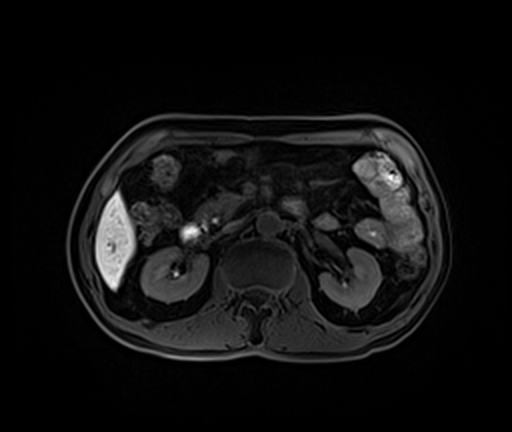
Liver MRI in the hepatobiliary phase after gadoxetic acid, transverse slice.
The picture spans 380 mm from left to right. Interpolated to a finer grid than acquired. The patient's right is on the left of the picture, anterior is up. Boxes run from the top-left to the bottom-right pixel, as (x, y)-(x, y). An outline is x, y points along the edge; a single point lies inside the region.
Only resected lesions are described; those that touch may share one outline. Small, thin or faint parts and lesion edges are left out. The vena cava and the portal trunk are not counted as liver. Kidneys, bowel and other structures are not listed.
The liver is seen at (96, 194)-(133, 289). The right paraspinal musculature lies at (150, 312)-(249, 347). The left paraspinal musculature lies at (266, 314)-(365, 351).
No resected lesion lies on this slice.